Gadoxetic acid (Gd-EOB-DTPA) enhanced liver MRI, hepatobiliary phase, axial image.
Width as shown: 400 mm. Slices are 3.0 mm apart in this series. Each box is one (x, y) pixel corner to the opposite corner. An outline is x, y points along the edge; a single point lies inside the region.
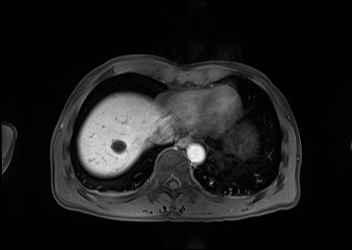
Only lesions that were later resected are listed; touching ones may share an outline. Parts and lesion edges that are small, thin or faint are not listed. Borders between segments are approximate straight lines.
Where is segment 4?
Outline 120,94 139,95 157,108 159,113 159,124 150,135 100,103 110,96.
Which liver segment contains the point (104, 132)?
Segment 8.
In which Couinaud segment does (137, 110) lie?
Segment 4.
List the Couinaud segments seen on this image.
Segments 4, 7 and 8.